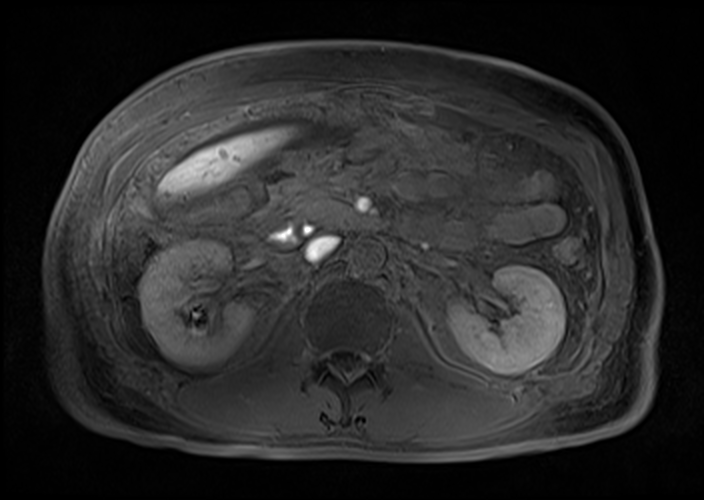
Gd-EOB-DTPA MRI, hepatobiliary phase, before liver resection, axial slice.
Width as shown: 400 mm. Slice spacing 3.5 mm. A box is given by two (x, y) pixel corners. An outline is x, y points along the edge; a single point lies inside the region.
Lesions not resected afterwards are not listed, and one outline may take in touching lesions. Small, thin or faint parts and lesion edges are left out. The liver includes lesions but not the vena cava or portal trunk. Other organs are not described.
Liver: outline (276, 126) (299, 129) (273, 153) (239, 175) (218, 183) (197, 197) (172, 199) (156, 195) (160, 180) (190, 154) (222, 140). Right paraspinal muscle group: outline (272, 376) (295, 376) (304, 392) (312, 388) (329, 390) (343, 406) (341, 419) (324, 419) (327, 431) (319, 435) (256, 437) (208, 423) (176, 403) (182, 386) (239, 386). The left paraspinal muscle group lies at outline (398, 374) (421, 376) (430, 382) (468, 392) (511, 396) (521, 404) (521, 411) (513, 419) (477, 437) (455, 443) (380, 441) (356, 415) (354, 400) (366, 392) (379, 392) (389, 398) (392, 382).
No resected lesion lies on this slice.